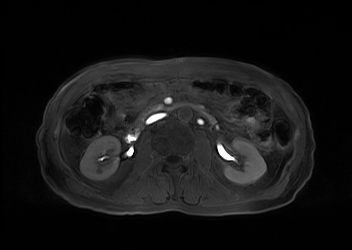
Hepatobiliary-phase MRI of the liver with Gd-EOB-DTPA, axial image.
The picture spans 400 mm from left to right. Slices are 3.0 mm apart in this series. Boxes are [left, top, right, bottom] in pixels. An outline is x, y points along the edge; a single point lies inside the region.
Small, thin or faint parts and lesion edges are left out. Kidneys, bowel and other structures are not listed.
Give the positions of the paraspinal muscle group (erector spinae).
The right paraspinal muscle group (erector spinae) lies at (159, 190). The left paraspinal muscle group (erector spinae) lies at (211, 194).